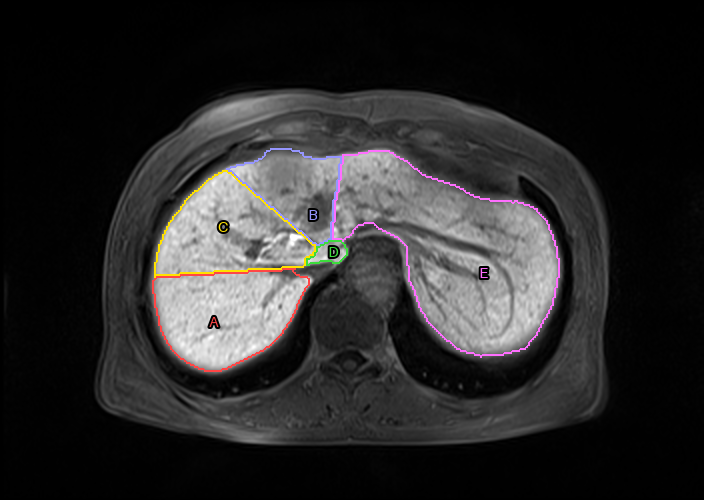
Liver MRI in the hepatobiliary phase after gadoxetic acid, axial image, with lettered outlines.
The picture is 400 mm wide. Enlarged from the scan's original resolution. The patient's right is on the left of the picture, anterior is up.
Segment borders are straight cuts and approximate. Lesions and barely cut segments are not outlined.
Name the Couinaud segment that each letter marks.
A: segment VII
B: segment IV
C: segment VIII
D: segment I
E: segment II